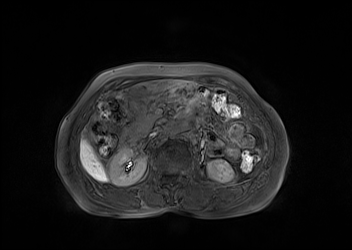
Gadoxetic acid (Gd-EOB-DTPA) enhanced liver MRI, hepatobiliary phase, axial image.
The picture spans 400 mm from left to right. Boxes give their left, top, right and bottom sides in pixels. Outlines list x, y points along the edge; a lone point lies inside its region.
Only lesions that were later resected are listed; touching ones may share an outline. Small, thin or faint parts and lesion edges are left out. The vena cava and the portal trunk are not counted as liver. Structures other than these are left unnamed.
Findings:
- Liver: outline (86, 129) (88, 132) (88, 137) (85, 140) (91, 145) (98, 161) (104, 168) (103, 170) (105, 172) (107, 178) (106, 181) (99, 180) (92, 176) (87, 171) (87, 169) (81, 160) (80, 140) (83, 137) (83, 131)
- Right paraspinal muscle group (erector spinae): (152, 196)
- Left paraspinal muscle group (erector spinae): (197, 195)
- Lesion: left=82, top=129, right=88, bottom=139; measuring 12 mm on this slice; hypointense relative to the liver